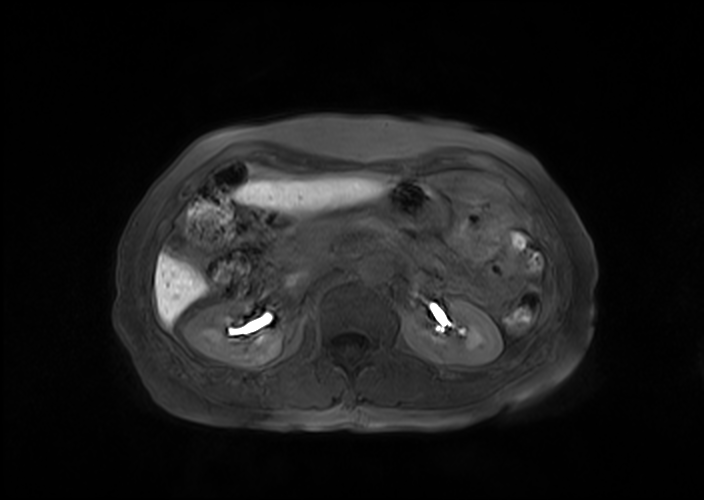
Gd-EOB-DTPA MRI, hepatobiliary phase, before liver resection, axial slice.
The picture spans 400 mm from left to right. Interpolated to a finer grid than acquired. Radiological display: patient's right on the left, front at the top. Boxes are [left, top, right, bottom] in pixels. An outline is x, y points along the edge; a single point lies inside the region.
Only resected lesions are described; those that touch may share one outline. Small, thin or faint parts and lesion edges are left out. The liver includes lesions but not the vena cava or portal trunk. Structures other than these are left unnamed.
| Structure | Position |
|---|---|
| liver | outline 160,256 189,268 203,282 203,291 186,303 171,319 166,319 160,313 158,305 156,268 and outline 326,180 379,180 383,191 349,205 317,209 270,209 234,199 234,192 248,182 |
| right paraspinal musculature | (299, 386) |
| left paraspinal musculature | (395, 384) |